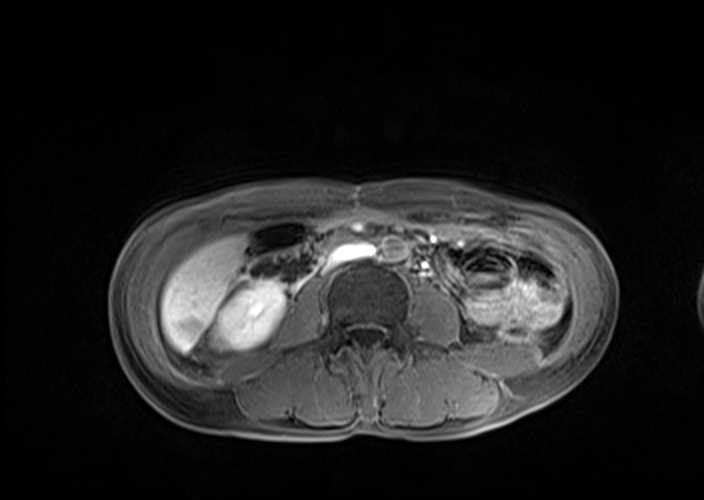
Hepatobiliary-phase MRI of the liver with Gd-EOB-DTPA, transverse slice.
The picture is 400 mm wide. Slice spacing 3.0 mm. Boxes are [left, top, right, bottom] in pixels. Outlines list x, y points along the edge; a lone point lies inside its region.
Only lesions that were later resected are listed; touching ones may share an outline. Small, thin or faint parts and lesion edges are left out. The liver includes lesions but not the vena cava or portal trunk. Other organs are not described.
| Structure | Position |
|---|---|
| liver | outline 238,232 247,238 243,263 237,271 227,274 231,283 221,296 213,317 189,353 172,349 162,333 160,321 162,294 168,282 200,248 |
| right paraspinal muscle group | [240, 352, 355, 421] |
| left paraspinal muscle group | [384, 354, 499, 421] |